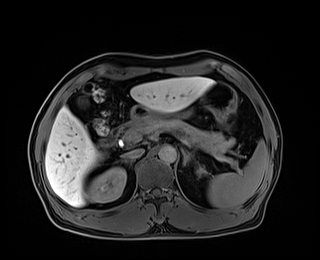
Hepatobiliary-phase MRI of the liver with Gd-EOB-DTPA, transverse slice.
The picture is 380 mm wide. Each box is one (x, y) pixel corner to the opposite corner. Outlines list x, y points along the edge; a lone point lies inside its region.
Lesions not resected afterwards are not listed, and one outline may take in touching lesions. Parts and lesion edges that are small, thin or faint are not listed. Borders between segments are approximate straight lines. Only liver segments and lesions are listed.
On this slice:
- Couinaud segment III: (130, 76) to (216, 111)
- Couinaud segment V: (46, 107) to (98, 157)
- Couinaud segment VI: (45, 154) to (99, 206)